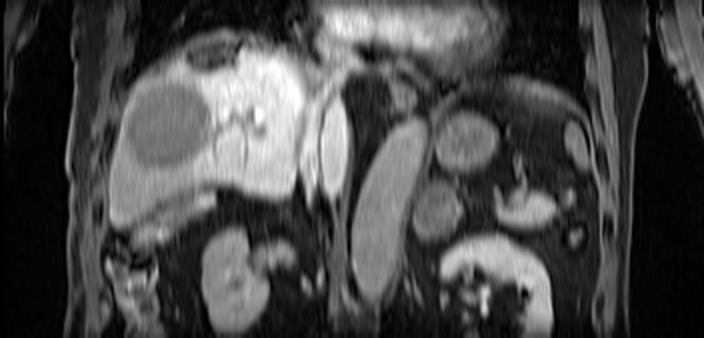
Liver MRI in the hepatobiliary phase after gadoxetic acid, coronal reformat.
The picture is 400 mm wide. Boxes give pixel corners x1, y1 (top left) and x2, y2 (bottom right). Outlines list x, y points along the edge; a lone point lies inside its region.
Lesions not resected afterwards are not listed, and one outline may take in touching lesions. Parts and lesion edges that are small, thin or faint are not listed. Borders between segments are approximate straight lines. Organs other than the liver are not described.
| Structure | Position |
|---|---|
| segment I (caudate lobe) | x1=320 y1=100 x2=347 y2=194 |
| segment V (right anterior section, inferior) | x1=108 y1=132 x2=301 y2=226 |
| segment VIII (right anterior section, superior) | x1=120 y1=42 x2=313 y2=131 |
| focal liver lesion | x1=120 y1=85 x2=209 y2=173; lying in segments V and VIII; measuring 60 mm on this slice; hypointense relative to the liver |